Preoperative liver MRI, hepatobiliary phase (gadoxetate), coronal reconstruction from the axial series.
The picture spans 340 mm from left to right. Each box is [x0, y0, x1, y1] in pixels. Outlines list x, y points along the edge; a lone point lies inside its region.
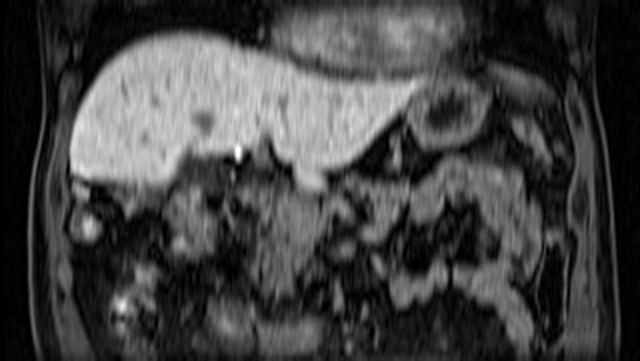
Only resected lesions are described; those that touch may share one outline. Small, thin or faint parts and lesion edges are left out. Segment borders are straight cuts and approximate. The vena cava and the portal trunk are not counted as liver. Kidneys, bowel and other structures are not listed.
The liver occupies outline 151,34 214,34 243,51 282,56 329,79 425,83 405,97 393,114 395,122 373,136 364,157 340,174 321,170 324,191 299,191 294,165 280,162 270,140 246,151 189,146 188,157 175,159 177,179 164,185 72,179 68,142 80,102 113,56.
This slice passes through no resected lesion.